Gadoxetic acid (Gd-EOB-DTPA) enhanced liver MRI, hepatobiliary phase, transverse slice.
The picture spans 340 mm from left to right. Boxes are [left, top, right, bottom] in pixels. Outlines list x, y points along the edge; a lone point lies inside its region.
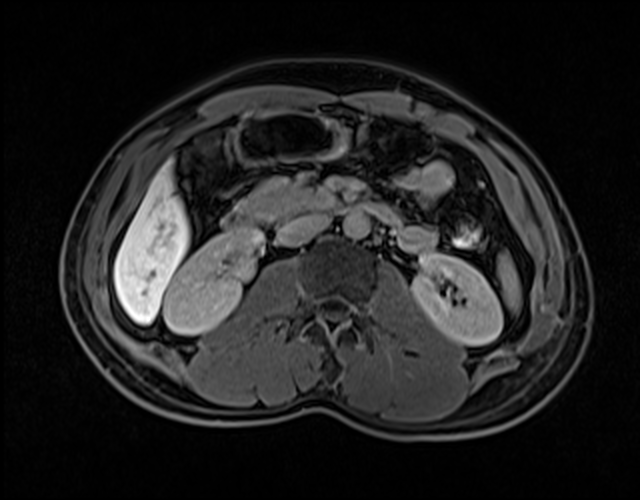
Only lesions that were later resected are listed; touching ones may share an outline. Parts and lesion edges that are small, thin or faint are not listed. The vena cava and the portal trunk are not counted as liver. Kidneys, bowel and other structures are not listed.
{"liver": "outline 164,166 169,168 173,195 183,212 185,249 161,294 155,315 142,323 124,307 116,289 114,268 126,232 154,176", "spleen": "outline 502,252 509,254 519,280 519,289 521,290 521,311 519,313 514,313 510,309 508,302 502,295 502,280 498,277 498,260", "right paraspinal musculature": "outline 276,336 286,348 301,340 311,346 317,356 317,381 307,391 296,391 289,401 279,405 266,405 263,399 253,403 222,403 202,395 190,383 188,368 198,354 239,350 258,338", "left paraspinal musculature": "outline 376,344 395,346 406,358 429,356 442,364 459,366 467,378 463,401 435,419 392,419 382,417 379,411 350,405 350,394 342,387 346,377 342,350 357,352 363,346 373,356"}
No resected lesion lies on this slice.